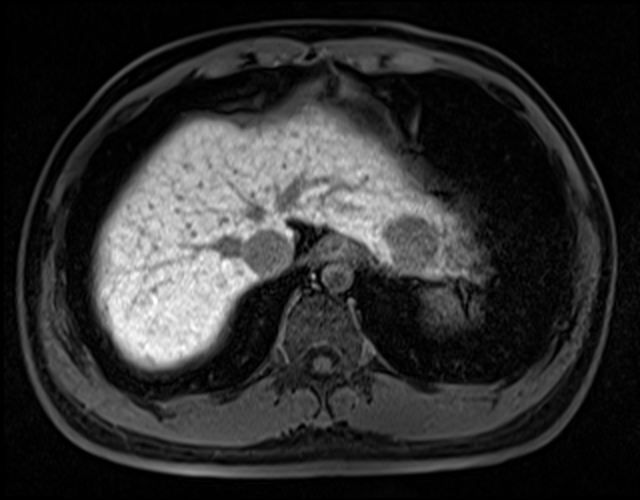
Hepatobiliary-phase MRI of the liver with Gd-EOB-DTPA, axial slice.
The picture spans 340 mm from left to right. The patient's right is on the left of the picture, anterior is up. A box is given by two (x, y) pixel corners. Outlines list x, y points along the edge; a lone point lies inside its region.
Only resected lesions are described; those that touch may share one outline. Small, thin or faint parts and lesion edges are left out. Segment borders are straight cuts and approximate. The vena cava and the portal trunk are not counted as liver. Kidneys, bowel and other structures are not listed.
{"liver": "outline (308, 110) (339, 116) (399, 162) (415, 187) (461, 228) (473, 258) (469, 273) (402, 271) (343, 231) (290, 217) (285, 223) (295, 232) (291, 241) (268, 227) (237, 246) (255, 279) (235, 298) (205, 349) (165, 367) (146, 367) (130, 359) (116, 343) (96, 297) (100, 234) (130, 180) (162, 140) (186, 122) (211, 118) (247, 128) (297, 118)", "spleen": "(428, 290)-(461, 323)", "focal liver lesion": "(380, 212)-(441, 271); in segment II; measuring 38 mm on this slice; hypointense to the surrounding liver"}